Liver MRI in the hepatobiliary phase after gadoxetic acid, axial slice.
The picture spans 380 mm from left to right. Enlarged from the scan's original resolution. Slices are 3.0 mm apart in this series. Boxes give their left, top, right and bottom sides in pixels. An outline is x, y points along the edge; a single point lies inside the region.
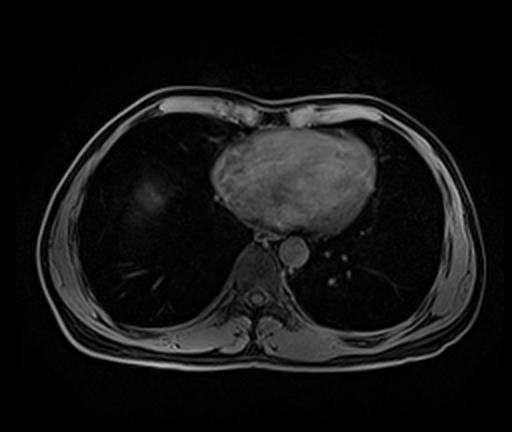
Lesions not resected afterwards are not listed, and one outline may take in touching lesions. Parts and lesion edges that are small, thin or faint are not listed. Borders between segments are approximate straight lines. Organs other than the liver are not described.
Couinaud segment VIII is seen at outline (148, 182) (157, 184) (161, 188) (163, 195) (167, 198) (159, 206) (159, 209) (155, 213) (146, 213) (145, 211) (142, 211) (138, 207) (136, 198) (134, 197) (134, 194) (138, 191) (138, 188) (142, 184) (147, 184).
This slice passes through no resected lesion.